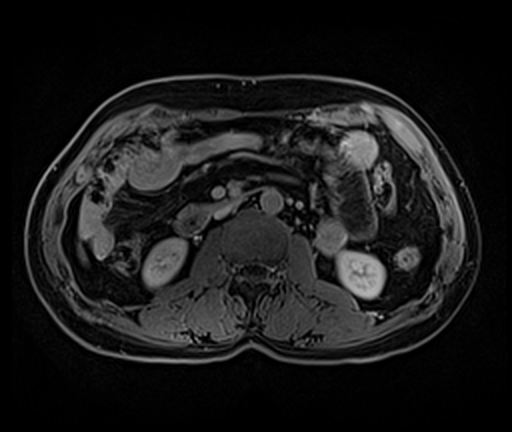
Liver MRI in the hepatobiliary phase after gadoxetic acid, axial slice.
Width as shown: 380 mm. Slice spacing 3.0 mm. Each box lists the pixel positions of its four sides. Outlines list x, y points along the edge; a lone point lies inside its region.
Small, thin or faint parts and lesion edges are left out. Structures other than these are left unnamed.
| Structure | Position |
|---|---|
| right paraspinal muscle group | outline (210, 290) (223, 290) (228, 298) (241, 300) (243, 317) (237, 324) (237, 333) (233, 337) (212, 339) (209, 331) (205, 335) (196, 335) (189, 327) (181, 337) (154, 337) (142, 329) (142, 310) (169, 304) (174, 300) (197, 302) |
| left paraspinal muscle group | outline (286, 292) (297, 292) (324, 308) (367, 316) (369, 331) (357, 339) (329, 345) (321, 331) (311, 329) (295, 339) (291, 333) (287, 339) (272, 339) (260, 323) (258, 304) (266, 296) (281, 298) |